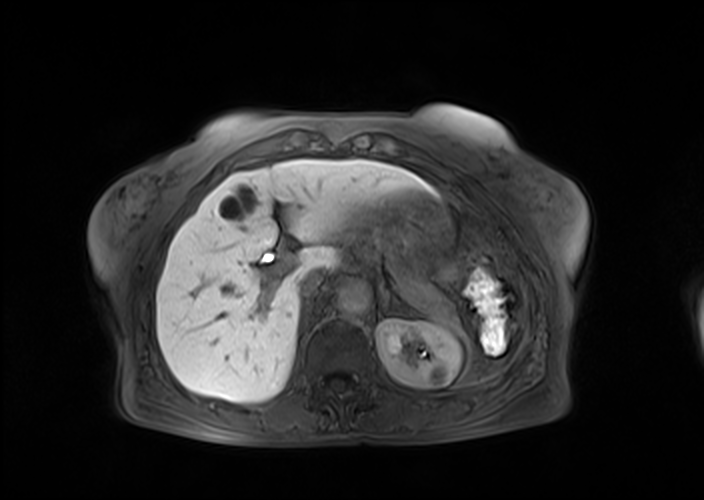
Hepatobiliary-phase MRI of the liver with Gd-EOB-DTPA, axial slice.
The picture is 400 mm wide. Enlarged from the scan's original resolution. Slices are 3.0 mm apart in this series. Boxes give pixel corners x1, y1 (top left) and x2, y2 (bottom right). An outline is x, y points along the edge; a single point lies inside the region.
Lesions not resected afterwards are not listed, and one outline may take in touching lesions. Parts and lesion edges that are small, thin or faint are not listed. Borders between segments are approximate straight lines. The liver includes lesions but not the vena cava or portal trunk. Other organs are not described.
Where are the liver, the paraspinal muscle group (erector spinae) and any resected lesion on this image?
Liver: outline 302,158 399,166 437,197 407,187 372,195 302,241 292,202 278,193 277,239 251,262 259,283 299,270 302,248 335,250 335,265 299,280 289,375 253,403 190,391 166,363 156,325 170,240 228,176. The right paraspinal muscle group (erector spinae) is seen at (296, 415). The left paraspinal muscle group (erector spinae) lies at (390, 410).